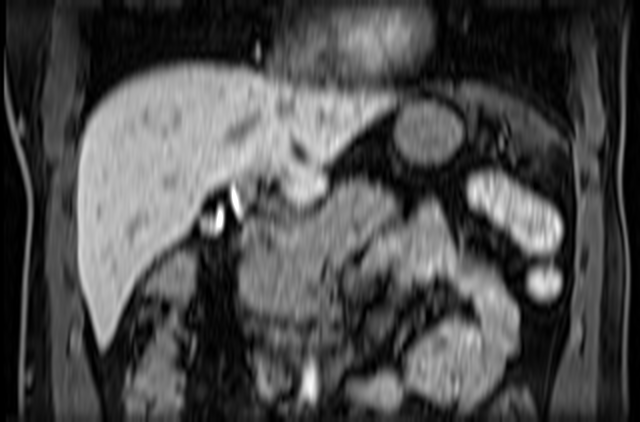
Gadoxetic acid (Gd-EOB-DTPA) enhanced liver MRI, hepatobiliary phase, coronal reconstruction from the axial series.
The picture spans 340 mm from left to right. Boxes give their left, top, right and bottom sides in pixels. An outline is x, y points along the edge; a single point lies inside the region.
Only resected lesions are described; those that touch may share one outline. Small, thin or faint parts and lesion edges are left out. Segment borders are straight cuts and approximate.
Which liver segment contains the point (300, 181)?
Segment I.
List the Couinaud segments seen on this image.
Segments I, II, IV, V and VIII.